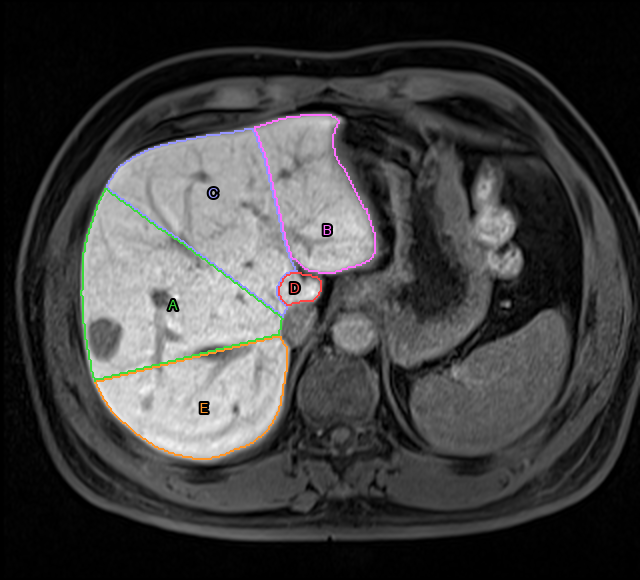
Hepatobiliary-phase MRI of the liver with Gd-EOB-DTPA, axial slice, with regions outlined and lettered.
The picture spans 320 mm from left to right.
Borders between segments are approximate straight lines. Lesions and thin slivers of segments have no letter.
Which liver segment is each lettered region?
A: segment VIII
B: segment II
C: segment IV
D: segment I
E: segment VII